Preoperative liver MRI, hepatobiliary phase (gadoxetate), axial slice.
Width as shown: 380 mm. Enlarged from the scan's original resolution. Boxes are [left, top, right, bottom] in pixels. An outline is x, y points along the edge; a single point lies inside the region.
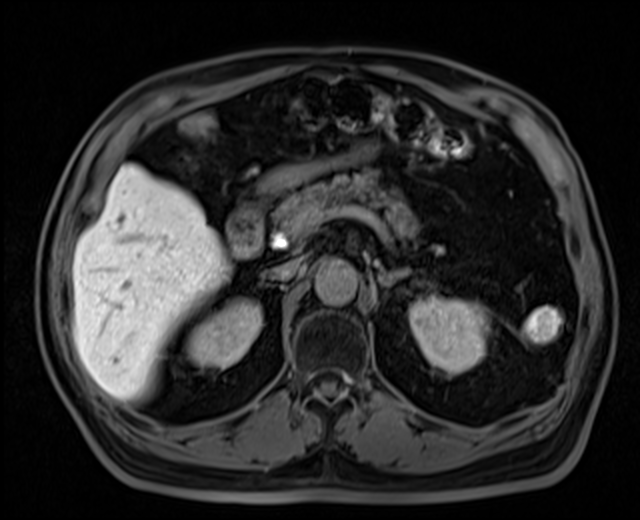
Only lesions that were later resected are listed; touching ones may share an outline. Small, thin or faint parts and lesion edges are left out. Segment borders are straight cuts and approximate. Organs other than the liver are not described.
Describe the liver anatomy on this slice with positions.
S4 occupies outline 126,164 141,166 156,178 185,190 199,202 203,213 198,215 110,191 116,172. S5 occupies [74, 192, 229, 315]. S6 lies at [74, 312, 187, 401].
This slice passes through no resected lesion.